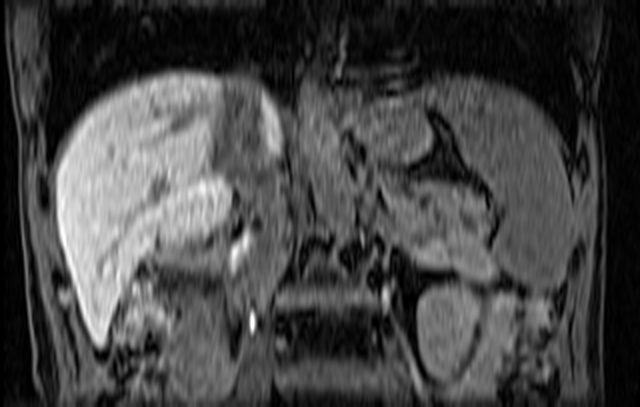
Preoperative liver MRI, hepatobiliary phase (gadoxetate), coronal reformat.
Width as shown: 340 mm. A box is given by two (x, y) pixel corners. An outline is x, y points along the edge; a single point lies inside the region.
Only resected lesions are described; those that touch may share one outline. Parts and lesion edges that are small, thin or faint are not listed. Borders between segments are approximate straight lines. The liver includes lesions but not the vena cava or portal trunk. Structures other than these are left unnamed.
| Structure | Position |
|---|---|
| liver | outline (161, 73) (204, 73) (207, 79) (217, 80) (209, 173) (227, 182) (229, 202) (214, 225) (192, 236) (155, 242) (141, 255) (119, 289) (103, 340) (105, 349) (96, 349) (86, 332) (88, 323) (78, 289) (72, 286) (74, 278) (60, 235) (58, 171) (68, 142) (91, 107) (115, 90) (140, 85) (143, 79) (158, 79) and outline (265, 96) (273, 103) (281, 125) (281, 139) (276, 152) (267, 152) (266, 142) (262, 139) (262, 103) |
| spleen | outline (437, 85) (512, 90) (547, 125) (559, 159) (567, 213) (573, 216) (567, 227) (560, 282) (539, 287) (510, 275) (496, 247) (506, 224) (506, 204) (472, 162) (454, 120) (428, 100) (428, 91) |